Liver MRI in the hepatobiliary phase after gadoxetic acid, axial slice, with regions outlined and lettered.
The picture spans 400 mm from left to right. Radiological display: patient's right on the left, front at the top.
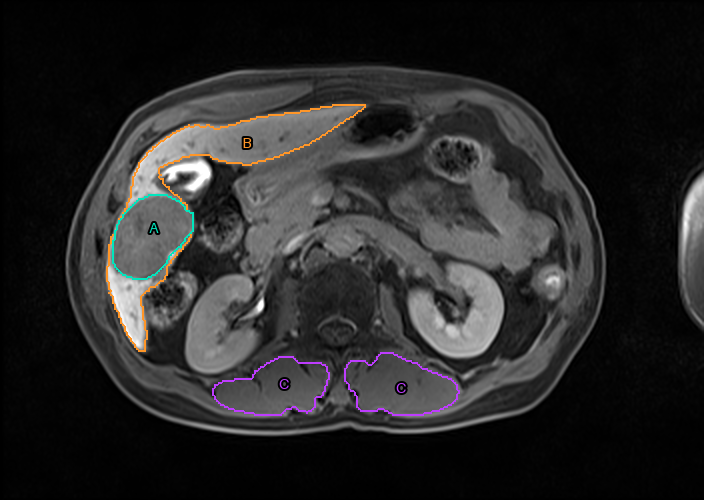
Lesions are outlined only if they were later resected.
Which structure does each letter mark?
A: focal liver lesion (later resected)
B: liver
C: paraspinal muscle group (erector spinae)